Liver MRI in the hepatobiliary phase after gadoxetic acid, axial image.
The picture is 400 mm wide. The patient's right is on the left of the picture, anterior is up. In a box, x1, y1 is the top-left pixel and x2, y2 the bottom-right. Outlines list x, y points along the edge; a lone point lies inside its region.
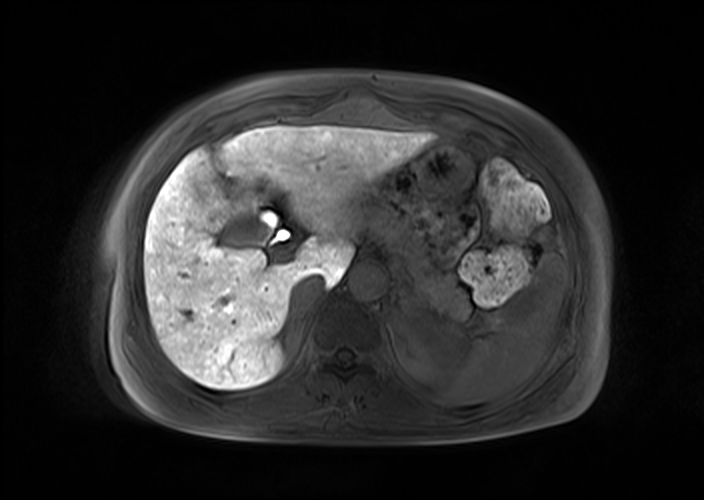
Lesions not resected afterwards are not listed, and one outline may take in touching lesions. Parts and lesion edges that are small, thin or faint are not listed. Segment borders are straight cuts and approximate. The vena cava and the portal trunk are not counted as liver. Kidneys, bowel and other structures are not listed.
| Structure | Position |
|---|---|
| liver | outline 262,126 433,132 437,141 365,188 361,235 337,285 326,289 316,273 289,290 279,375 251,389 212,389 170,361 150,323 146,220 178,162 205,146 217,179 247,196 217,245 295,262 318,234 273,183 230,177 214,163 220,144 |
| spleen | outline 546,254 559,254 563,289 555,302 543,355 519,383 495,397 450,399 460,364 496,334 503,334 514,318 530,307 538,262 |